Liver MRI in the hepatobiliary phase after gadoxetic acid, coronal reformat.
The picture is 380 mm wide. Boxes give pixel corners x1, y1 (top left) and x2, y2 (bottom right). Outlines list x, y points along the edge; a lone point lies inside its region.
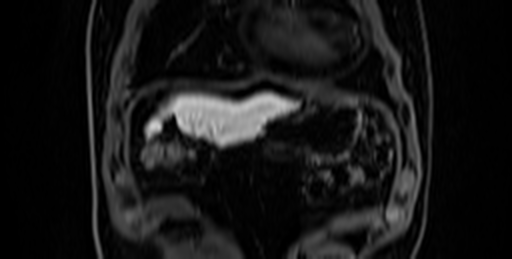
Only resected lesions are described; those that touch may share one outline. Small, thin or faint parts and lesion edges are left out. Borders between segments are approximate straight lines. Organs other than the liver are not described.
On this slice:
- Couinaud segment III: outline 174,97 218,97 221,101 284,97 293,104 267,120 254,137 234,141 232,145 217,145 207,137 193,137 180,128 172,108
- Couinaud segment IV: outline 173,97 171,102 173,112 169,112 167,116 163,118 161,128 159,128 156,133 149,133 146,128 148,122 151,121 152,118 160,112 162,106 167,105
No lesion that was later resected is cut by this slice.